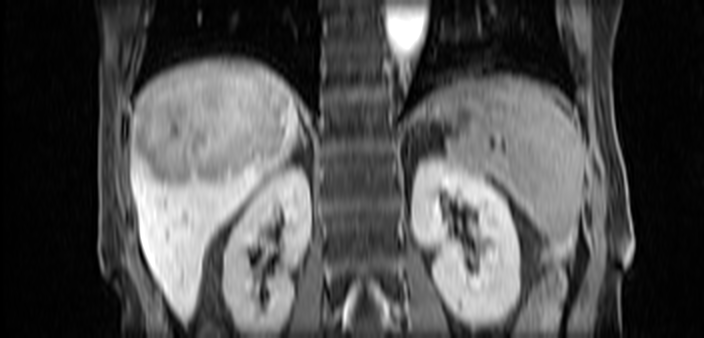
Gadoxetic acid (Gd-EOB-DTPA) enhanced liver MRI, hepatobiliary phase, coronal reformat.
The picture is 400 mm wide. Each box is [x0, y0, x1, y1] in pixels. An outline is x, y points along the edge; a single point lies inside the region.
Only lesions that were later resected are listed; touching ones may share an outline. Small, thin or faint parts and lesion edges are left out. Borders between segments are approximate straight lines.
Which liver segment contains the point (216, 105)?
Segment 7.
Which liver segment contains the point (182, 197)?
Segment 6.
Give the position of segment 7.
Outline 197,58 246,58 249,63 260,63 263,69 276,74 283,85 291,85 289,93 293,96 297,125 288,152 138,152 138,101 142,91 159,74 176,69 179,63 194,63.
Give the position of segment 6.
Outline 138,153 283,154 281,162 259,175 257,183 237,209 211,233 203,249 201,278 190,316 179,316 174,310 144,252 138,215.
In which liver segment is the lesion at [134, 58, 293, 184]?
Segment 7 with extension into segment 6.
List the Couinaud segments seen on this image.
Segments 6 and 7.
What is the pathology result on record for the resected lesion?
Hepatocellular carcinoma.